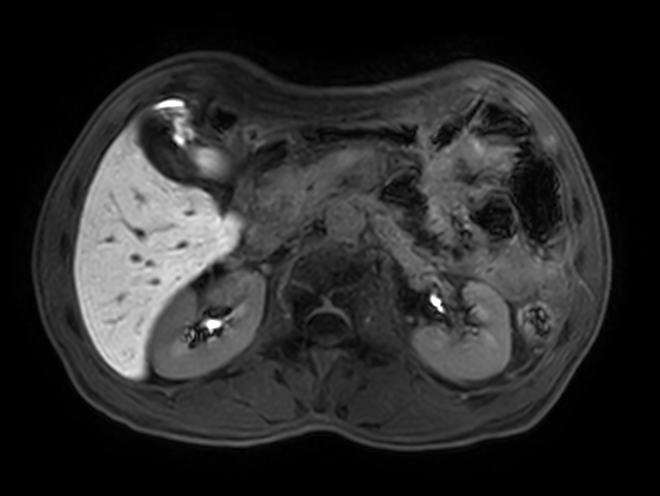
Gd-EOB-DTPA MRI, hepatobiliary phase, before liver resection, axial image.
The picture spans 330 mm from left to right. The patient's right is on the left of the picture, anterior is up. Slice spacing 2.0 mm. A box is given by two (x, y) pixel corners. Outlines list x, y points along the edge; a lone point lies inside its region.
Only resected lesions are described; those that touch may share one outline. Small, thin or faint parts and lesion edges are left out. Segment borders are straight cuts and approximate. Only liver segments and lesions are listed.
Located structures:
- Couinaud segment V: outline (126, 130) (133, 130) (141, 153) (164, 178) (201, 190) (222, 218) (231, 218) (237, 224) (235, 239) (227, 251) (215, 255) (74, 263) (90, 186) (106, 152)
- Couinaud segment VI: outline (216, 254) (221, 255) (178, 287) (155, 316) (143, 348) (143, 373) (130, 377) (114, 369) (86, 329) (74, 264)
This slice passes through no resected lesion.